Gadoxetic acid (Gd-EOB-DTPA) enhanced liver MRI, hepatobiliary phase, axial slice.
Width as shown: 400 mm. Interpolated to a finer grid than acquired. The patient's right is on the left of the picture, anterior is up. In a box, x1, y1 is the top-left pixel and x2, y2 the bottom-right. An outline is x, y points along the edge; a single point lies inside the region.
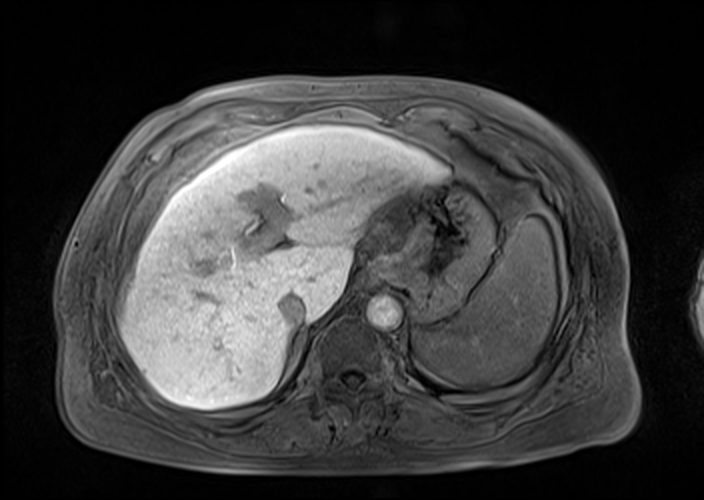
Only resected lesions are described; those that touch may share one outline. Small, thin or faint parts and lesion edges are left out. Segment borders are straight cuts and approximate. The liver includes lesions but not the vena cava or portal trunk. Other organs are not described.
{"liver": "x1=122 y1=126 x2=449 y2=409", "spleen": "outline 528,218 545,226 553,262 553,313 535,351 507,377 489,381 452,381 428,369 416,351 420,332 460,329 484,284 504,263 508,242"}
This slice passes through no resected lesion.